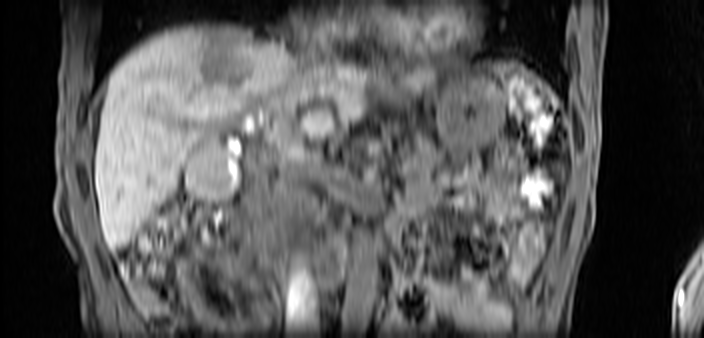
Gadoxetic acid (Gd-EOB-DTPA) enhanced liver MRI, hepatobiliary phase, coronal reformatted image.
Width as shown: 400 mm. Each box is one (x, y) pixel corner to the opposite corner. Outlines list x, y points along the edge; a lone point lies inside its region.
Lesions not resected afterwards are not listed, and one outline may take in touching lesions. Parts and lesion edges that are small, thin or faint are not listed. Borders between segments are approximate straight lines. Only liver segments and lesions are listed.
{"segment I": "outline 317,106 324,106 327,111 331,112 331,120 335,122 337,130 327,131 324,136 307,136 302,130 300,122 304,120 309,111 314,111", "segment II": "(348, 86)", "segment IV": "outline 275,52 282,53 287,67 295,70 301,95 315,91 312,99 301,99 292,110 276,110 270,104 270,96 278,93 275,84 254,83 256,75 264,72 270,54", "segment V": "outline 98,143 217,143 217,151 213,157 187,157 175,175 177,188 171,191 171,199 157,205 136,231 127,231 123,246 114,252 106,246 98,215 94,178", "segment VIII": "outline 163,26 246,26 261,42 272,42 275,51 253,83 275,85 277,93 269,96 275,110 255,110 251,120 245,120 236,131 223,131 220,142 98,142 110,75", "focal liver lesion": "outline 207,26 246,26 253,37 259,38 255,51 249,54 253,59 251,77 245,80 242,89 227,89 224,83 206,83 208,75 198,72 204,61 200,38; located in segment VIII; measuring 41 mm on this slice; hypointense relative to the liver"}